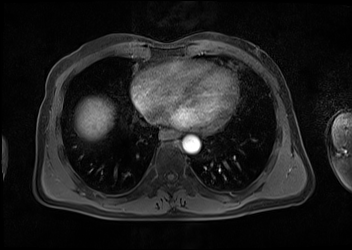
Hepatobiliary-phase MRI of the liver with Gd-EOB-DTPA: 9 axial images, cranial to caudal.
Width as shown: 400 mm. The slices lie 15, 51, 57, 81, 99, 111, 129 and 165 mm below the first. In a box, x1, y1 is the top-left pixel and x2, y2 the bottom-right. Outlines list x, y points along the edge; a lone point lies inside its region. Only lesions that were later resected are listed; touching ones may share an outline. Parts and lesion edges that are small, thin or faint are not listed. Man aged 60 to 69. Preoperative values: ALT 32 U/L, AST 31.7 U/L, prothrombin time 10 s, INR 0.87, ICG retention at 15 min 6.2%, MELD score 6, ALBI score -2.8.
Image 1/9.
Seen here: the liver.
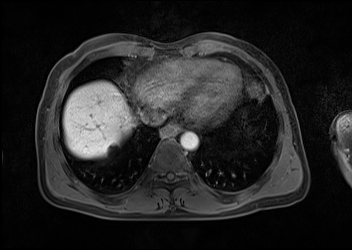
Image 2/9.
Seen here: the liver.
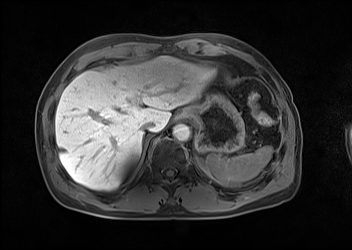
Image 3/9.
Seen here: the liver.
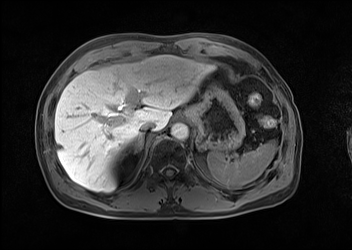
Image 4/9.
Seen here: the liver.
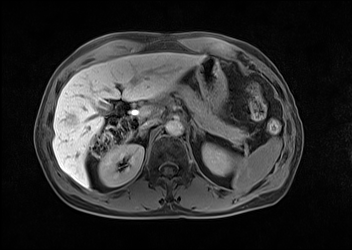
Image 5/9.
Seen here: the liver.
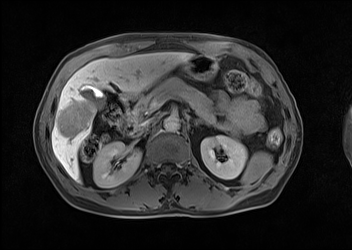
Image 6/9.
Seen here: the liver. Lesion at x1=57 y1=100 x2=91 y2=138, measuring 49 mm on this slice, hypointense to the surrounding liver.
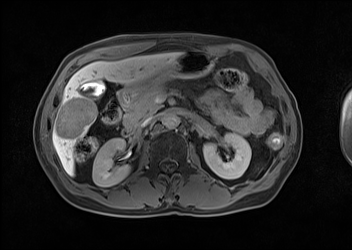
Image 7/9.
Seen here: the liver. Lesion at x1=55 y1=97 x2=97 y2=138, measuring 56 mm on this slice, darker than the surrounding parenchyma.
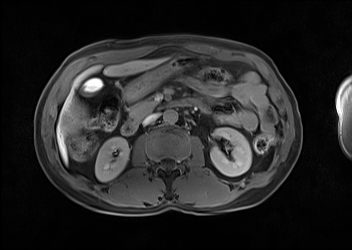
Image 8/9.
Seen here: the liver. Lesion at x1=62 y1=101 x2=83 y2=132, longest diameter 37 mm here, hypointense to the surrounding liver.
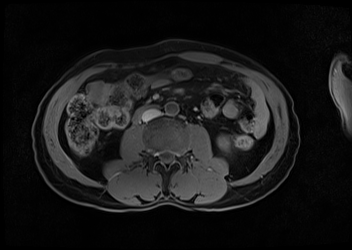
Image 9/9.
Seen here: the liver.
Impression: lesion, up to 56 mm across; later resected. Pathology result on record: hepatocellular carcinoma.
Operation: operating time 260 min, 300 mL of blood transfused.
Outcome: no grade B/C post-hepatectomy liver failure.